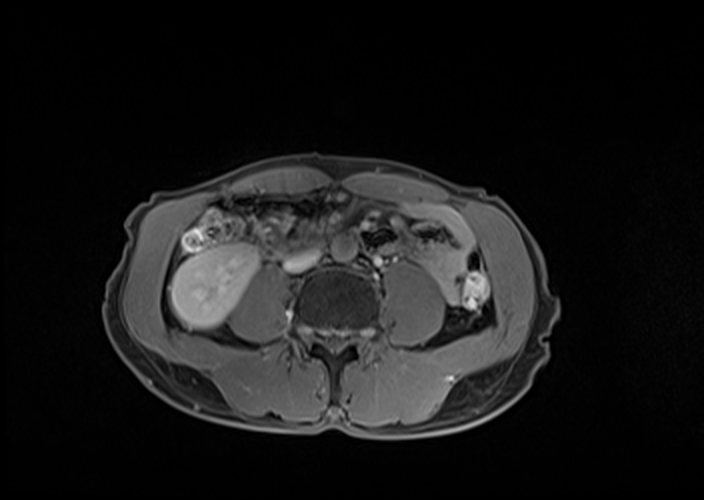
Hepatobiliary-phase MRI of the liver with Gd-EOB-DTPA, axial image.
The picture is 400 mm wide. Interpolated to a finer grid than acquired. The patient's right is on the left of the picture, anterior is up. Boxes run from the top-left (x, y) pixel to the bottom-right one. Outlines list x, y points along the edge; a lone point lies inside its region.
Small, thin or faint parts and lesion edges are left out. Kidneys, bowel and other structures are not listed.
The right paraspinal musculature lies at outline 278,350 285,350 287,354 288,374 302,362 317,362 325,372 327,411 317,421 284,421 277,413 248,415 232,405 218,387 218,370 234,364 257,362. Left paraspinal musculature: outline 386,350 395,350 422,372 451,378 455,383 417,423 388,421 356,425 350,421 344,407 344,372 352,364 359,368 377,360.